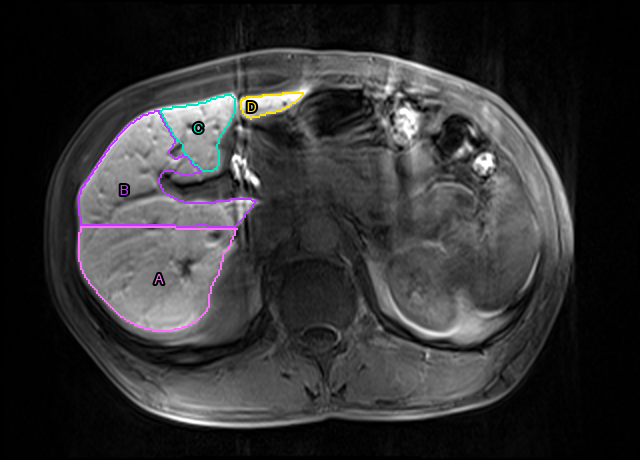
Hepatobiliary-phase MRI of the liver with Gd-EOB-DTPA, transverse slice, with lettered outlines.
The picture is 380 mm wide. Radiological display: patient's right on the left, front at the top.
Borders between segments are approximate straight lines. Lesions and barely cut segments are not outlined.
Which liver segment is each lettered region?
A: segment 6
B: segment 5
C: segment 4
D: segment 3